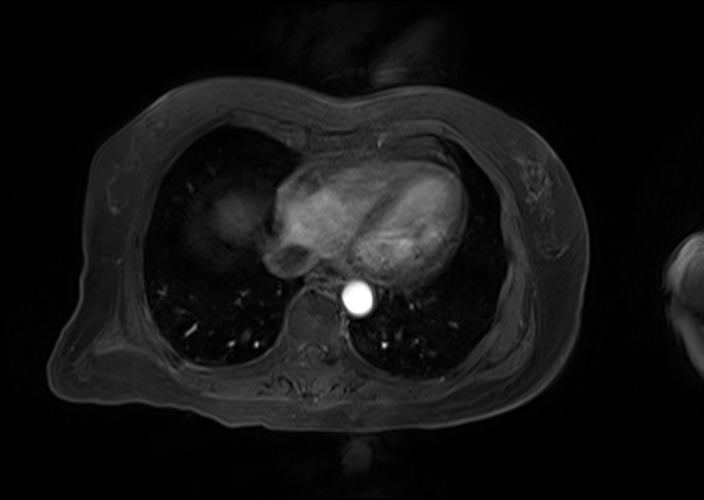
Gd-EOB-DTPA MRI, hepatobiliary phase, before liver resection, axial slice.
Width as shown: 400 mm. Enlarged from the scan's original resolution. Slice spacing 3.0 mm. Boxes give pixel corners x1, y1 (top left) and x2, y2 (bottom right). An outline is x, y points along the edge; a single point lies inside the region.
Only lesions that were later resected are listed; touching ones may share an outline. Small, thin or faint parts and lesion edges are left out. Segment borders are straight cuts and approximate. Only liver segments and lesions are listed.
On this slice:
- Segment IV (left medial section): (241, 207)
- Segment VIII (right anterior section, superior): (228, 218)
No resected lesion lies on this slice.